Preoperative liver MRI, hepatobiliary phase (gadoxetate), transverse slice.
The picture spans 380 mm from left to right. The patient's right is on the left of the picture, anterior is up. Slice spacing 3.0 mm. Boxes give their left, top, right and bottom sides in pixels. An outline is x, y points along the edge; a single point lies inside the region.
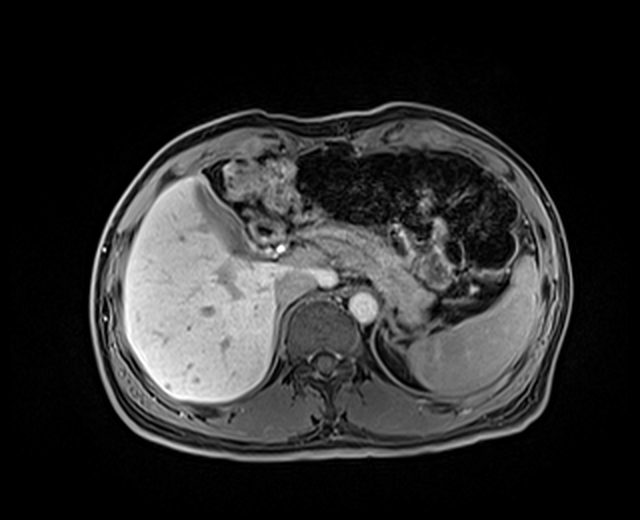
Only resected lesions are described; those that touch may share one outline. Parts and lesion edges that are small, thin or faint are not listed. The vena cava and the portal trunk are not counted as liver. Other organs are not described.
The liver lies at box left=124, top=178, right=283, bottom=401 and point (327, 278). The spleen occupies outline (524, 258) (529, 258) (533, 266) (535, 297) (527, 333) (513, 359) (473, 389) (440, 393) (424, 385) (408, 367) (408, 346) (449, 332) (499, 306) (512, 289) (514, 270).
No resected lesion lies on this slice.